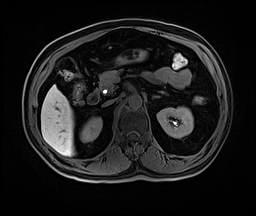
Gadoxetic acid (Gd-EOB-DTPA) enhanced liver MRI, hepatobiliary phase, transverse slice.
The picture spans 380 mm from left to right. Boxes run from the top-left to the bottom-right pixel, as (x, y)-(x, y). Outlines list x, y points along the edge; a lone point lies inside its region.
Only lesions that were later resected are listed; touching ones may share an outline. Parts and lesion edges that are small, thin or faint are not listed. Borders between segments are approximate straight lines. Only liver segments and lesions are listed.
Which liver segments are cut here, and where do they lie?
Couinaud segment V lies at (57, 113). Couinaud segment VI lies at (60, 140).
No lesion that was later resected is cut by this slice.